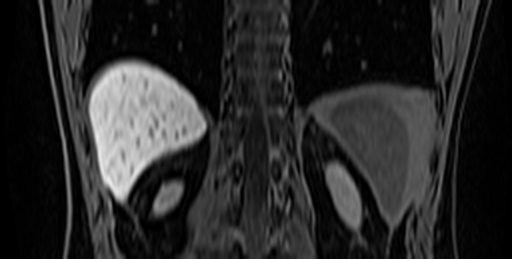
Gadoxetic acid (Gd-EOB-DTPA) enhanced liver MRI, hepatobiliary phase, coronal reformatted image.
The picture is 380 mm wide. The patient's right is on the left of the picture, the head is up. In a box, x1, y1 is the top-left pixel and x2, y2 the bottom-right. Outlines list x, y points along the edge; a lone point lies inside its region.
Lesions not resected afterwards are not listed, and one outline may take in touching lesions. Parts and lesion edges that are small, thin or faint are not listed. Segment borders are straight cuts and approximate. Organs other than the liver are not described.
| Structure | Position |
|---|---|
| Couinaud segment VI | x1=90 y1=117 x2=207 y2=201 |
| Couinaud segment VII | x1=86 y1=61 x2=205 y2=116 |
This slice passes through no resected lesion.